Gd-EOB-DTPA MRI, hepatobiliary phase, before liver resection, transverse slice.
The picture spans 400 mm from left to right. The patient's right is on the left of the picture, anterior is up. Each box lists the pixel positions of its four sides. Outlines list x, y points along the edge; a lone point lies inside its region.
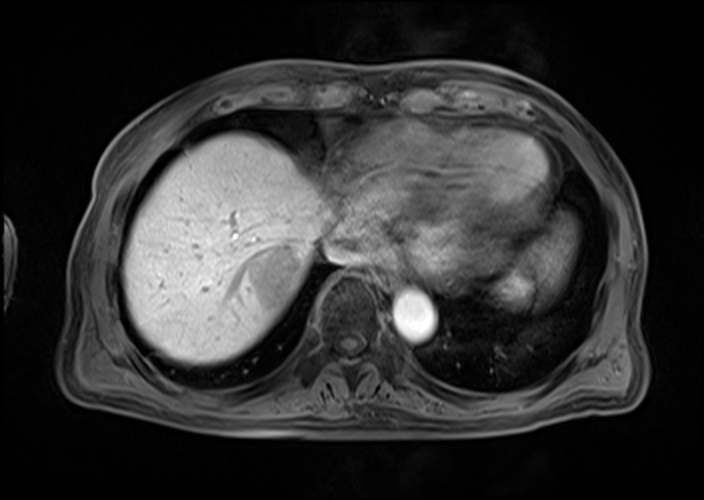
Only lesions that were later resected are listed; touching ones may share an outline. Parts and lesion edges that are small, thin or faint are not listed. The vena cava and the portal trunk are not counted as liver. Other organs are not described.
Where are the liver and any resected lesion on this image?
The liver is seen at left=124, top=134, right=325, bottom=365. The liver lesion occupies left=248, top=250, right=299, bottom=309, measuring 35 mm on this slice, hypointense to the surrounding liver.